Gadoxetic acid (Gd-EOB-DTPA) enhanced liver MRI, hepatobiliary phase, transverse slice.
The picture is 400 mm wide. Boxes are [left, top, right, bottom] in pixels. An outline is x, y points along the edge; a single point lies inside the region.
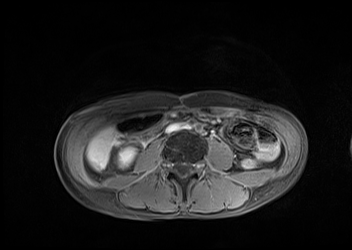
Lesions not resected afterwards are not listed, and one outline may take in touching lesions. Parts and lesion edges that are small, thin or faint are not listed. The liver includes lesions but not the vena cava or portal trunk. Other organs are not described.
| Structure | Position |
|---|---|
| liver | [87, 126, 113, 171] |
No lesion that was later resected is cut by this slice.